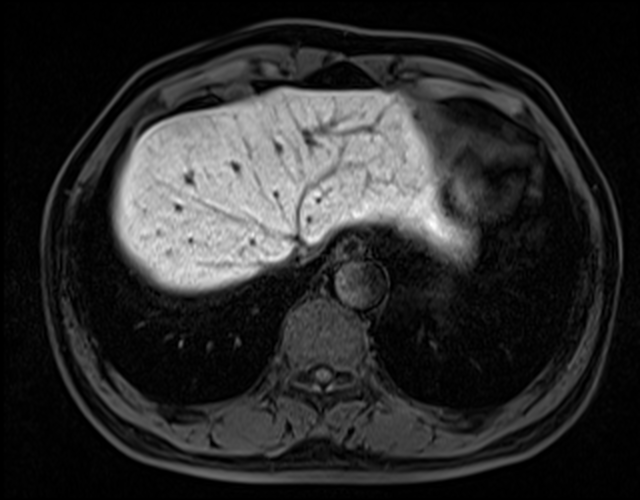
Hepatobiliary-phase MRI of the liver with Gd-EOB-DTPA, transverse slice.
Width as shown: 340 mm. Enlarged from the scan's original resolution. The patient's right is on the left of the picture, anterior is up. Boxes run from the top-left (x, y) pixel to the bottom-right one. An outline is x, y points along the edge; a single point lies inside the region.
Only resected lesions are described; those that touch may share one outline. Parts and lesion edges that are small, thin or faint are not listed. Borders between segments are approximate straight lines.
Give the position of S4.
Outline 282,86 317,90 315,243 305,239 288,243 156,127 160,122 186,114 241,104.
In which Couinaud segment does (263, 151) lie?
S4.
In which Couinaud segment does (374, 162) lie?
S2.
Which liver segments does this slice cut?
S2, S4, S7 and S8.
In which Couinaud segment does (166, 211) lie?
S8.